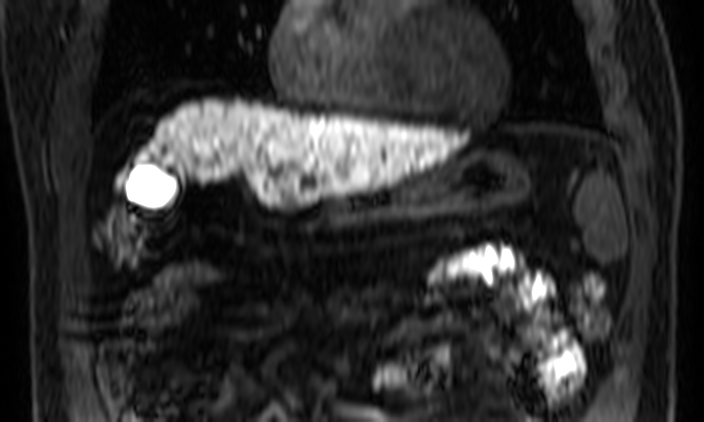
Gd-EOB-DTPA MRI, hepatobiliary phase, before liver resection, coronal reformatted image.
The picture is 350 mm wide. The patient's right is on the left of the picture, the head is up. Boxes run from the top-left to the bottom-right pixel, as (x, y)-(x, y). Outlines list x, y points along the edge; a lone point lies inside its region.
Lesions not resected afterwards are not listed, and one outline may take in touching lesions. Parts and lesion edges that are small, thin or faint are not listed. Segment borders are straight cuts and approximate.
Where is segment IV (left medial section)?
Outline (205, 100) (236, 100) (238, 104) (260, 104) (263, 109) (271, 109) (261, 125) (261, 143) (250, 172) (234, 172) (220, 180) (193, 184) (183, 172) (167, 168) (165, 160) (132, 159) (146, 155) (162, 121) (189, 104) (203, 104).
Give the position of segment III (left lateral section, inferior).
Outline (253, 164) (429, 165) (429, 167) (416, 168) (414, 172) (406, 172) (394, 184) (385, 184) (382, 188) (369, 188) (366, 192) (345, 192) (342, 196) (311, 196) (300, 204) (267, 204) (258, 195) (258, 190) (252, 183) (250, 173).
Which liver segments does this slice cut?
Segments II, III and IV.
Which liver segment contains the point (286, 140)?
Segment II (left lateral section, superior).